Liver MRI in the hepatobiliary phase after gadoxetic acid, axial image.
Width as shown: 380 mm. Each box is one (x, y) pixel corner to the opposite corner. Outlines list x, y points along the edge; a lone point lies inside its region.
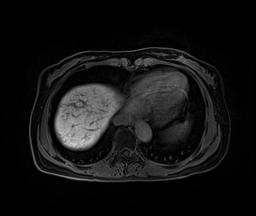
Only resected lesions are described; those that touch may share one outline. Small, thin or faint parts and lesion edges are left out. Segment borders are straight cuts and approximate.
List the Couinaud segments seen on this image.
Segments II, IV, VII and VIII.
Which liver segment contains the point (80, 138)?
Segment VII.
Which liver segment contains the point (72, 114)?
Segment VIII.
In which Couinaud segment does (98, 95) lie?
Segment IV.
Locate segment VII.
Outline 106,122 107,122 107,123 105,128 99,135 97,139 91,145 83,148 73,148 65,145 59,138 57,133 57,132.